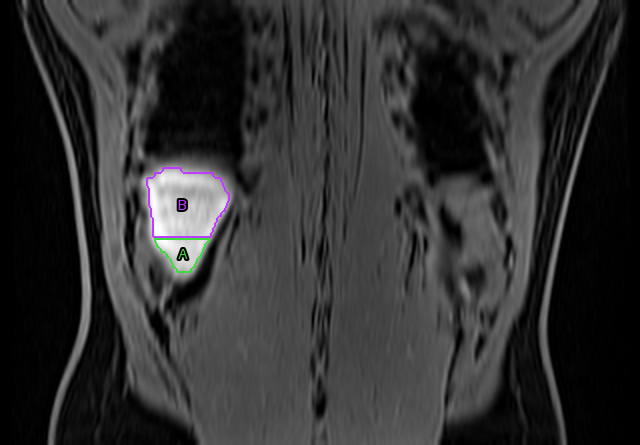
Gd-EOB-DTPA MRI, hepatobiliary phase, before liver resection, coronal reformat, with lettered outlines.
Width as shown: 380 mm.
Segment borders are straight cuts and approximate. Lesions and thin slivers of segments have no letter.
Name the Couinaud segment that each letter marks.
A: segment 6
B: segment 7